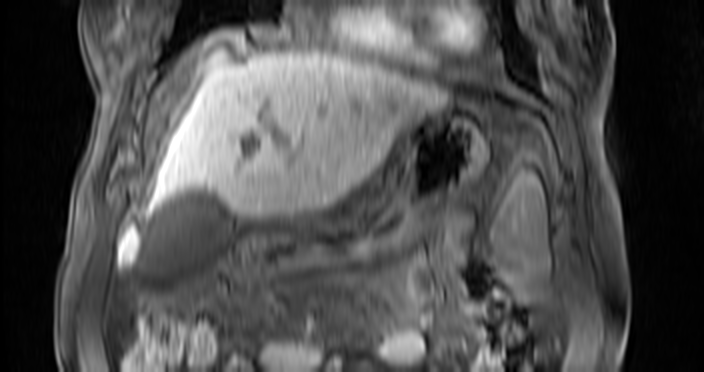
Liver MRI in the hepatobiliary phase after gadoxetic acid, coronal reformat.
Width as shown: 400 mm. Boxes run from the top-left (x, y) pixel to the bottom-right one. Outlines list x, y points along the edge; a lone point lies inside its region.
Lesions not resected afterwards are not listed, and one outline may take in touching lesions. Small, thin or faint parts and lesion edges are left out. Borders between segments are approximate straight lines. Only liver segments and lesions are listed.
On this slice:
- Segment II: outline 311,52 374,58 381,70 412,76 415,87 436,87 445,94 447,103 444,109 423,109 418,121 252,121 250,111 258,108 267,93 290,87
- Segment III: outline 251,122 405,122 401,132 407,138 395,140 376,173 357,179 348,191 339,191 320,208 301,208 298,214 235,214 212,186 226,186 238,178 240,157 246,157 256,143
- Segment IV: outline 261,52 308,52 309,56 290,86 267,92 257,108 249,111 253,138 245,138 239,146 237,178 229,179 226,185 184,185 180,170 162,158 198,88 213,64 250,64
- Segment V: outline 127,227 135,228 139,248 132,266 119,266 118,251 and outline 161,162 172,163 173,167 179,170 179,178 183,181 183,185 180,191 173,193 172,197 163,197 158,208 149,208 148,204 152,201 156,190